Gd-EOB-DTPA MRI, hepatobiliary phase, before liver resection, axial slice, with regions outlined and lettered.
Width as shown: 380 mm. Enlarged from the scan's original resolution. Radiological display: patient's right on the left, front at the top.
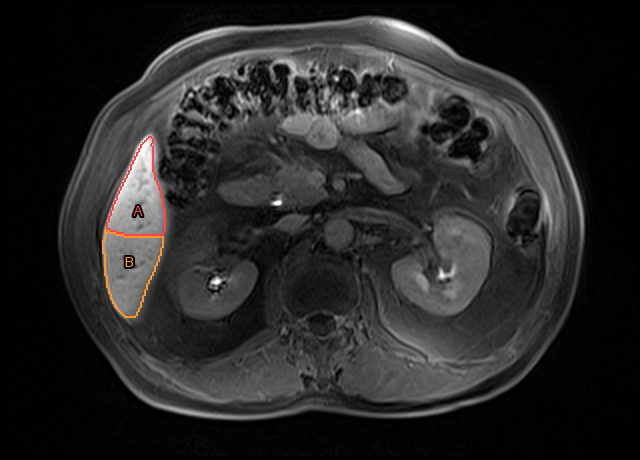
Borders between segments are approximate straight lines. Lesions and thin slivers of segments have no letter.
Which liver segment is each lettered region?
A: Couinaud segment V
B: Couinaud segment VI